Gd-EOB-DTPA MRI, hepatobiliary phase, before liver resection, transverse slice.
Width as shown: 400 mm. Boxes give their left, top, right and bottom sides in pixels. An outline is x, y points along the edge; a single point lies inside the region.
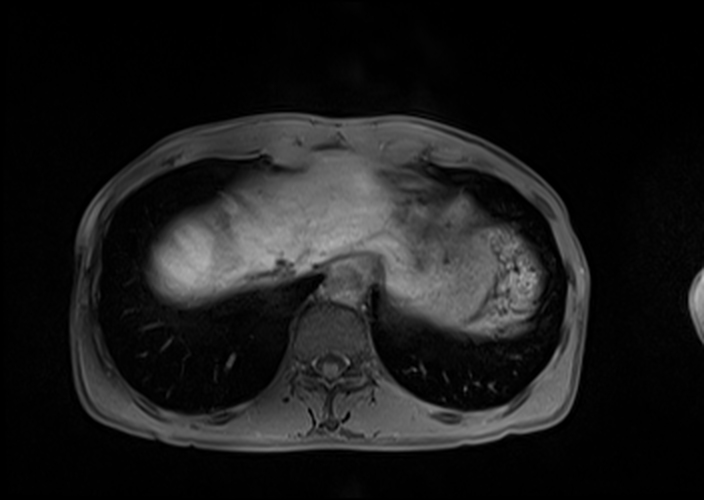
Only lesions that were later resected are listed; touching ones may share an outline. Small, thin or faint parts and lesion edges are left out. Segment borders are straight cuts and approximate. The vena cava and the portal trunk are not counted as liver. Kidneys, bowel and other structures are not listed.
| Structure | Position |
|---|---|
| liver | outline (320, 154) (355, 156) (387, 196) (409, 254) (403, 287) (390, 285) (384, 256) (371, 249) (334, 253) (312, 263) (303, 273) (296, 271) (295, 261) (280, 257) (267, 269) (197, 297) (174, 295) (158, 283) (158, 252) (180, 224) (223, 226) (236, 212) (249, 210) (280, 184) (303, 176) |
No lesion that was later resected is cut by this slice.